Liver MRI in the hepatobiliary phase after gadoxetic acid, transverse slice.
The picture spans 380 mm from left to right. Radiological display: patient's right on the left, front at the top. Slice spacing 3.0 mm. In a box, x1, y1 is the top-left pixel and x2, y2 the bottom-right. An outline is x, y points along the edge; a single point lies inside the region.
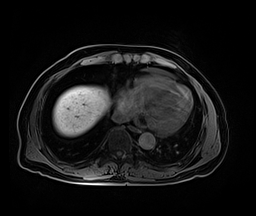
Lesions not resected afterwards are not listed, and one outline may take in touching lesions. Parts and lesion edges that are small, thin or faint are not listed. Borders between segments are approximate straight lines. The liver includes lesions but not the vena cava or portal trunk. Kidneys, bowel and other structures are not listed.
The liver is seen at x1=54 y1=86 x2=108 y2=135.